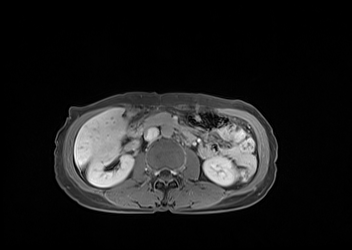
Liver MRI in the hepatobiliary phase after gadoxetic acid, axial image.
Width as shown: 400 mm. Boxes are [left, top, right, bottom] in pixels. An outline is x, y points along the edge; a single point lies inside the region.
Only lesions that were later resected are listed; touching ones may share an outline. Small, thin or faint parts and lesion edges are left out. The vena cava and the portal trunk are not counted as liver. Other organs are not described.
{"liver": "[74, 108, 125, 166]", "right paraspinal muscle group (erector spinae)": "[103, 186, 160, 207]", "left paraspinal muscle group (erector spinae)": "[166, 184, 223, 208]"}